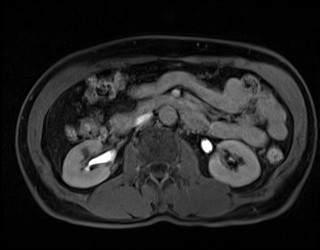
Hepatobiliary-phase MRI of the liver with Gd-EOB-DTPA, transverse slice.
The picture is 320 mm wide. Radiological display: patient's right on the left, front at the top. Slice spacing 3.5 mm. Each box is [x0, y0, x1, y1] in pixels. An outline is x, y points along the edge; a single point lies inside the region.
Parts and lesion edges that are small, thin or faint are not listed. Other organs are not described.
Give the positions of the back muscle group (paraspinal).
The right back muscle group (paraspinal) is seen at outline 149,186 158,187 160,197 156,204 151,206 150,213 145,217 106,217 90,207 90,200 97,192 105,192 120,187 131,187 141,191 143,188. The left back muscle group (paraspinal) lies at outline 174,184 184,188 200,186 223,194 230,201 229,209 218,216 204,217 192,212 182,216 175,211 174,206 166,195 167,190.